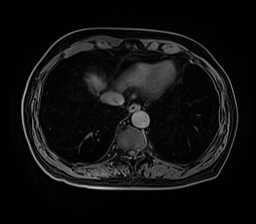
Hepatobiliary-phase MRI of the liver with Gd-EOB-DTPA: 9 axial slices through the liver, ordered from head to feet.
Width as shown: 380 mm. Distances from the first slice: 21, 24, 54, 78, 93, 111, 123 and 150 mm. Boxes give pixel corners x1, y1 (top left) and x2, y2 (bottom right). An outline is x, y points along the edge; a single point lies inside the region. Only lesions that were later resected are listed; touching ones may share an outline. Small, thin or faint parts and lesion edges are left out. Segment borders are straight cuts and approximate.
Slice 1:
Shows S4.
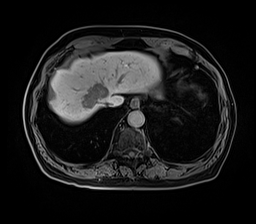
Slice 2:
Shows S1, S2, S4, S7 and S8. Lesion at x1=82 y1=84 x2=109 y2=108, in S8 with extension into S4, 46 mm across on this slice, hypointense relative to the liver.
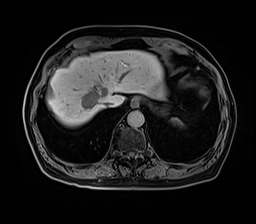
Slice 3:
Shows S1, S2, S4, S7 and S8. Lesion at outline 98,83 101,83 102,85 107,89 107,94 104,97 101,97 92,108 84,108 81,102 81,97 83,95 85,95 91,89 95,89 98,95 102,93 102,90 97,84, lying in S8, extending into S4, measuring 46 mm on this slice, darker than the surrounding parenchyma.
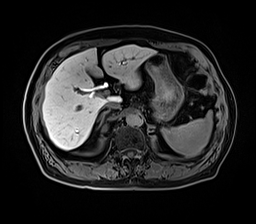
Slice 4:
Shows S1, S3, S4, S5 and S6.
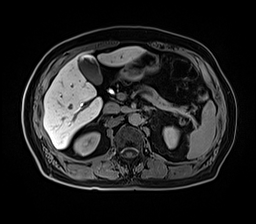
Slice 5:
Shows S3, S5 and S6.
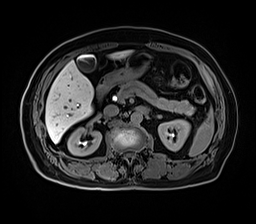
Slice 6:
Shows S3, S5 and S6.
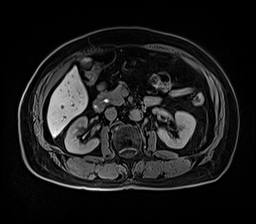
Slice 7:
Shows S5 and S6.
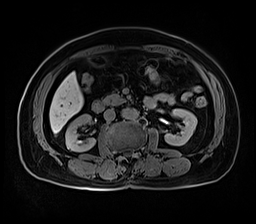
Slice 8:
Shows S5 and S6.
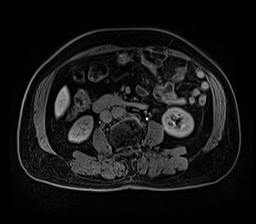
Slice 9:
Shows the liver.
Impression: lesion in S8, up to 47 mm across; later resected. Pathology result on record: intrahepatic cholangiocarcinoma.